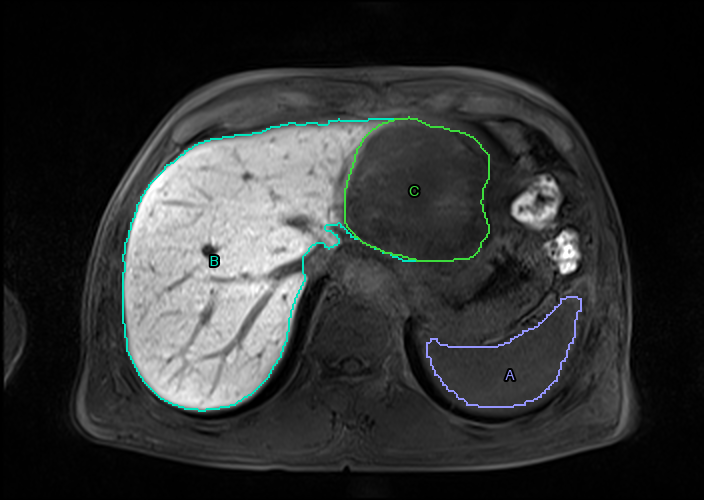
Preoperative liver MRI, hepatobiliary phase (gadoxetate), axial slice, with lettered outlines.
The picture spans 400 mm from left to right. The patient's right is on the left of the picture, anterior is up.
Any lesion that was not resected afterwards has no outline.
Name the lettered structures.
A: spleen
B: liver
C: hepatic lesion (later resected)